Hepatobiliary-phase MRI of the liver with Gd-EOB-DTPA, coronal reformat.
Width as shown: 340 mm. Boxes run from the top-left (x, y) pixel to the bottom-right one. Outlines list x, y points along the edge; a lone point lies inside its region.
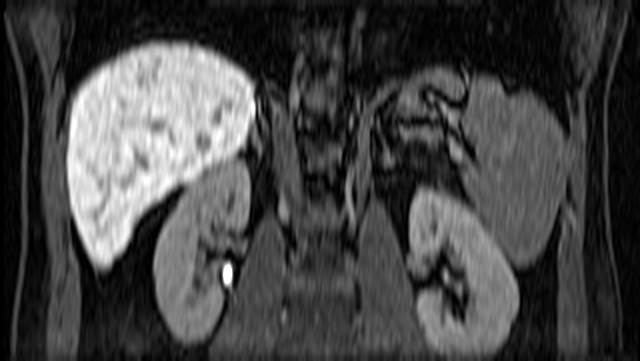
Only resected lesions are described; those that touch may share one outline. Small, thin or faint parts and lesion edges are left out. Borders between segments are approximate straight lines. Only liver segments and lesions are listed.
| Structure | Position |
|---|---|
| segment VI | outline 70,130 247,130 247,133 243,145 224,163 203,168 193,179 179,179 158,202 151,202 133,221 121,252 115,253 108,264 97,264 90,258 80,235 70,201 |
| segment VII | (70, 39) to (253, 129) |
This slice passes through no resected lesion.